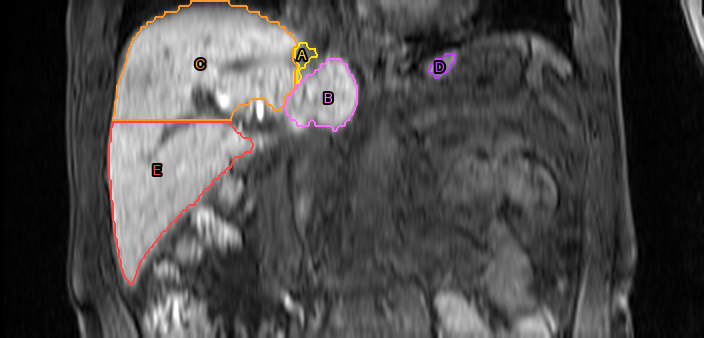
Hepatobiliary-phase MRI of the liver with Gd-EOB-DTPA, coronal reconstruction from the axial series, with lettered outlines.
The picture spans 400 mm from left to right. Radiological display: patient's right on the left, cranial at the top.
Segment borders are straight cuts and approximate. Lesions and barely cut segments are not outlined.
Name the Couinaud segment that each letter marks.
A: segment IV
B: segment I
C: segment VIII
D: segment II
E: segment V